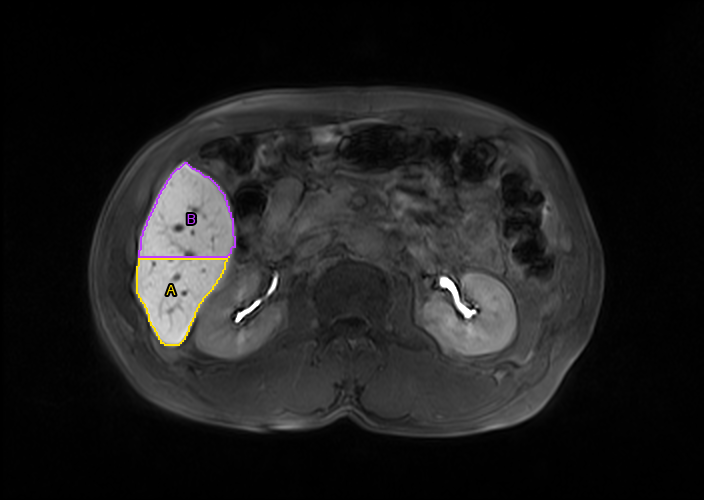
Gd-EOB-DTPA MRI, hepatobiliary phase, before liver resection, axial image, with lettered outlines.
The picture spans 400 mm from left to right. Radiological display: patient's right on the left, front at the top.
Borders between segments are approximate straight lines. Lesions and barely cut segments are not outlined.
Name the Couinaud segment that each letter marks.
A: segment VI (right posterior section, inferior)
B: segment V (right anterior section, inferior)